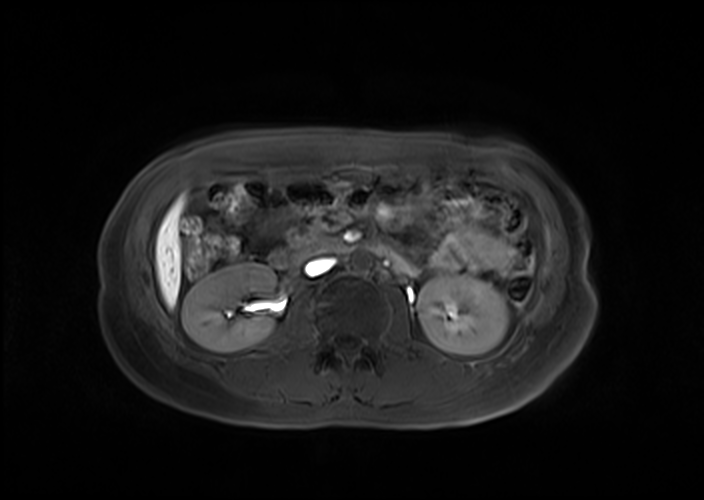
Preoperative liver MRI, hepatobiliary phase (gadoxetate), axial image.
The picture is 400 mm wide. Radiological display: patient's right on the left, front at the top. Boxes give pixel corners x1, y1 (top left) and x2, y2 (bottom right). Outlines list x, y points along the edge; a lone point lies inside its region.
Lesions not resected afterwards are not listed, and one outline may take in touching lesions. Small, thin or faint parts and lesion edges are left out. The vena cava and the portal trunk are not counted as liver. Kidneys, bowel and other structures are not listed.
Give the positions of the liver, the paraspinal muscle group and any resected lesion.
The liver occupies x1=156 y1=192 x2=185 y2=309. Right paraspinal muscle group: (293, 379). The left paraspinal muscle group lies at (402, 380).
No lesion that was later resected is cut by this slice.